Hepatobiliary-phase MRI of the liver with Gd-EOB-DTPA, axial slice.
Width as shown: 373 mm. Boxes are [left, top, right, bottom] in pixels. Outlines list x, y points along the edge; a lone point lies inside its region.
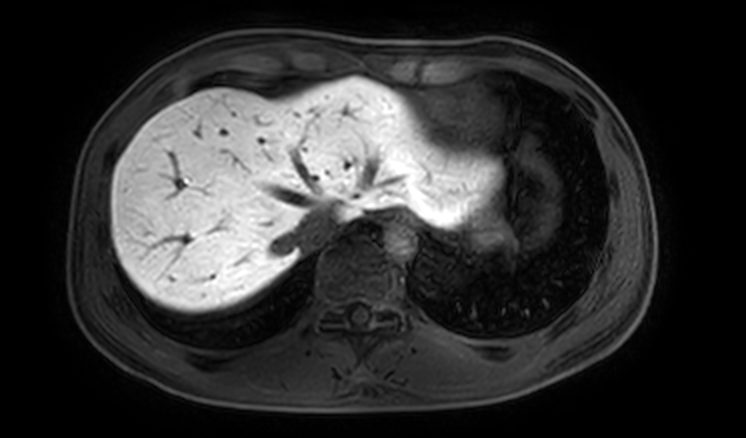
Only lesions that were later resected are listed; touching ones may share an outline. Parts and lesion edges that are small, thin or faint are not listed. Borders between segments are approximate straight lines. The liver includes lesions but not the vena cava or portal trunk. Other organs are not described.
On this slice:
- Liver: [114, 74, 503, 311]